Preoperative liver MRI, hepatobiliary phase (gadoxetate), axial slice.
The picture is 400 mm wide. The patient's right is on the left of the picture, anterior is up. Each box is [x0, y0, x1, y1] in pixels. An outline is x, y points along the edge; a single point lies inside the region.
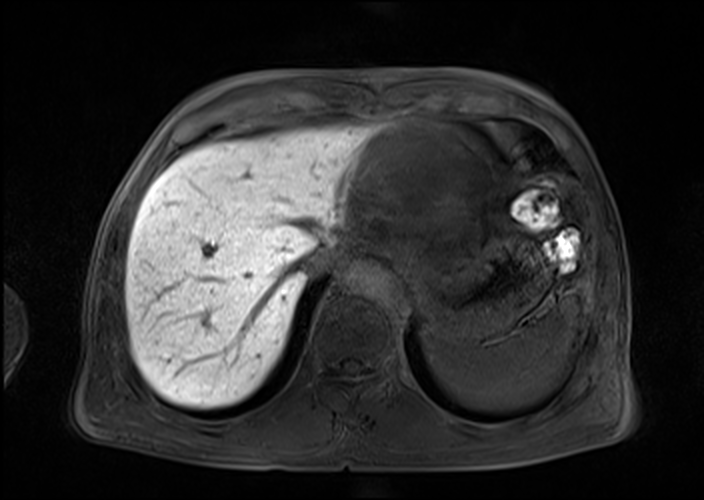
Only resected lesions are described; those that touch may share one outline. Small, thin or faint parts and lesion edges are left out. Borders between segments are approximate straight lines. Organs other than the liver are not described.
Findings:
- Segment 2: (413, 188)
- Segment 4: (271, 178)
- Segment 7: (205, 348)
- Segment 8: (183, 237)
- Focal liver lesion: [344, 120, 489, 259]; in segment 2; longest diameter 92 mm here; darker than the surrounding parenchyma